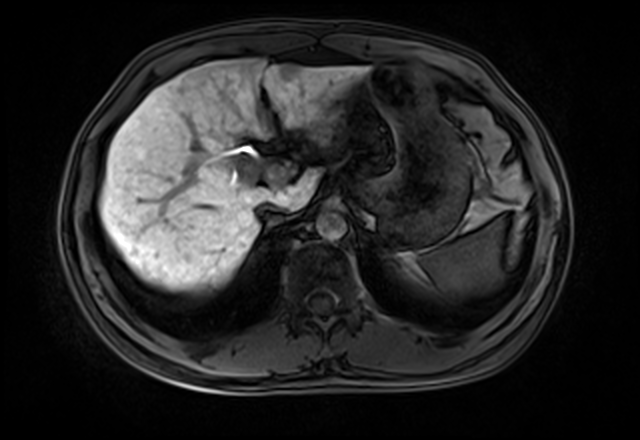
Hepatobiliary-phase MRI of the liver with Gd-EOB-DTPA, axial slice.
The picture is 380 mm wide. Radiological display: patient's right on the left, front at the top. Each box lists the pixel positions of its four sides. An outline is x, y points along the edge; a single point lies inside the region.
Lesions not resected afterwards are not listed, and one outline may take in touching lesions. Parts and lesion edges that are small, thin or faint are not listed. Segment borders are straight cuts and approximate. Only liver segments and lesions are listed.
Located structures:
- Segment 1: (294, 197)
- Segment 3: (301, 94)
- Segment 4: (227, 91)
- Segment 7: (174, 243)
- Segment 8: (168, 132)
- Lesion: left=278, top=64, right=301, bottom=81; in segment 3; measuring 14 mm on this slice; darker than the surrounding parenchyma